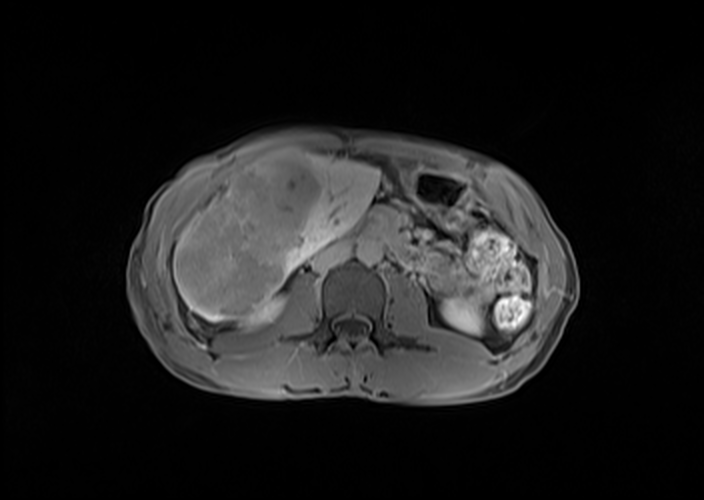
Preoperative liver MRI, hepatobiliary phase (gadoxetate), axial image.
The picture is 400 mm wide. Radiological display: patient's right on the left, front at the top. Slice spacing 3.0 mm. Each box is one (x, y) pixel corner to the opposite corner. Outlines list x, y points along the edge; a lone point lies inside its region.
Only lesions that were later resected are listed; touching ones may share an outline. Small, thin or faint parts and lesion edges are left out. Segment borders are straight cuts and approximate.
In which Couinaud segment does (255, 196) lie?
Segment 5.
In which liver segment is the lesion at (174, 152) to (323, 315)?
Segments 4, 5 and 6.
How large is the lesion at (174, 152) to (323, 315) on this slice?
About 103 mm.
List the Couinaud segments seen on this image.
Segments 4, 5 and 6.